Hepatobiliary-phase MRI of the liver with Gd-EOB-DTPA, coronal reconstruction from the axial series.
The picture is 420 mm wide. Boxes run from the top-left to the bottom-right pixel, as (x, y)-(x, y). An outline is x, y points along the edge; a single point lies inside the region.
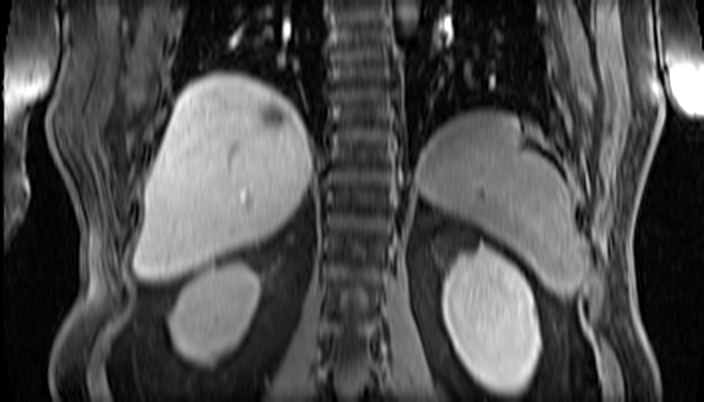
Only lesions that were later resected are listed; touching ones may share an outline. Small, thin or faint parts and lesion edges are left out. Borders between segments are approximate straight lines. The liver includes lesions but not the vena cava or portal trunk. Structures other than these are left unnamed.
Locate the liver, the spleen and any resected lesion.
Liver: outline (205, 80) (248, 80) (266, 95) (283, 101) (301, 126) (311, 169) (305, 177) (305, 189) (268, 235) (219, 250) (200, 265) (191, 265) (167, 280) (146, 280) (134, 270) (146, 214) (146, 182) (168, 134) (174, 106) (193, 85) (203, 85). The spleen lies at outline (474, 116) (507, 121) (517, 131) (521, 149) (534, 151) (555, 172) (569, 229) (583, 262) (571, 295) (548, 290) (536, 267) (486, 225) (428, 199) (418, 174) (424, 157) (442, 131) (448, 131) (456, 121) (472, 121). Liver lesion: outline (260, 106) (281, 106) (283, 111) (287, 111) (289, 119) (282, 120) (280, 125) (269, 125) (267, 120) (262, 119), in segment 7, measuring 19 mm on this slice, hypointense to the surrounding liver.